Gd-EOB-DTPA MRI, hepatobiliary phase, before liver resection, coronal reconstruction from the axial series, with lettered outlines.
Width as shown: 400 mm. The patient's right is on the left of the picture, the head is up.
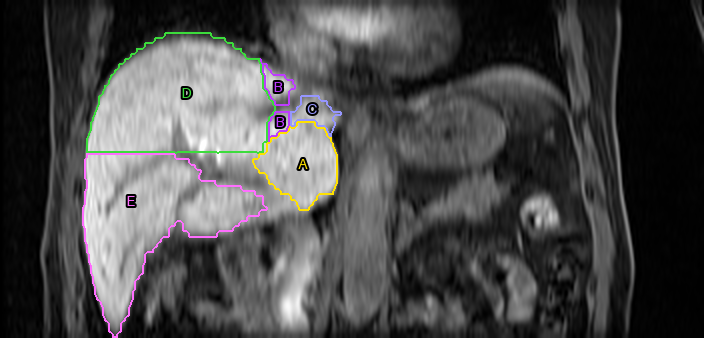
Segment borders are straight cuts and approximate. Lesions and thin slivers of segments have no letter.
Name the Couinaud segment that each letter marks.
A: segment I
B: segment IV
C: segment II
D: segment VIII
E: segment V